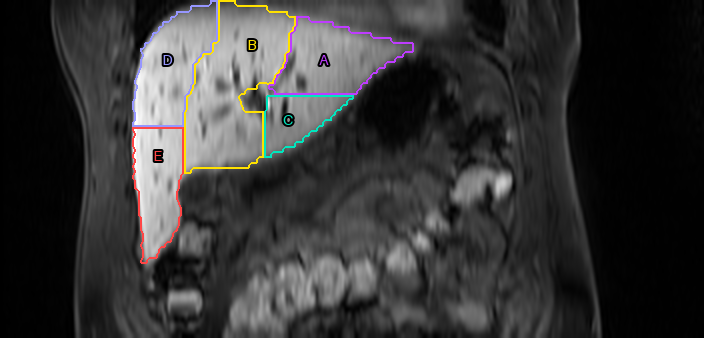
Hepatobiliary-phase MRI of the liver with Gd-EOB-DTPA, coronal reconstruction from the axial series, with lettered outlines.
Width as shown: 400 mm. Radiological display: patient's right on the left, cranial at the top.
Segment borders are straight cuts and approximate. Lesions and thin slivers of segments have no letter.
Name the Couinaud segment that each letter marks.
A: segment II (left lateral section, superior)
B: segment IV (left medial section)
C: segment III (left lateral section, inferior)
D: segment VIII (right anterior section, superior)
E: segment V (right anterior section, inferior)